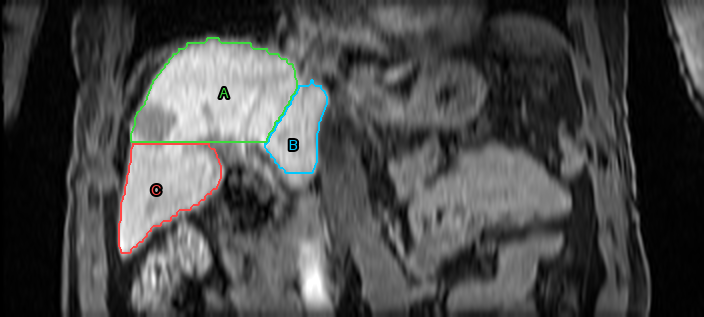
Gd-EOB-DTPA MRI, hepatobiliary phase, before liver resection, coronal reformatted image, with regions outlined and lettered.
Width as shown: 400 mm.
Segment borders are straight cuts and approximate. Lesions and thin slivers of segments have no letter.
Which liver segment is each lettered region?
A: segment 8
B: segment 1
C: segment 5